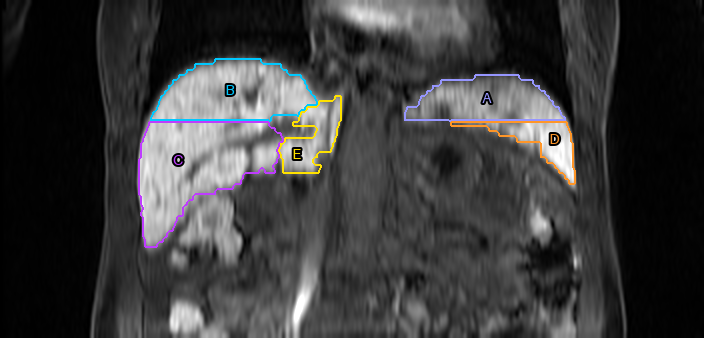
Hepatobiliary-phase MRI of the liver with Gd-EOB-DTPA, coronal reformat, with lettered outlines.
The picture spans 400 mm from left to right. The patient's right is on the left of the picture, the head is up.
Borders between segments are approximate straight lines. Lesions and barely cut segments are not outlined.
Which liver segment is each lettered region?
A: Couinaud segment II
B: Couinaud segment VIII
C: Couinaud segment V
D: Couinaud segment III
E: Couinaud segment I